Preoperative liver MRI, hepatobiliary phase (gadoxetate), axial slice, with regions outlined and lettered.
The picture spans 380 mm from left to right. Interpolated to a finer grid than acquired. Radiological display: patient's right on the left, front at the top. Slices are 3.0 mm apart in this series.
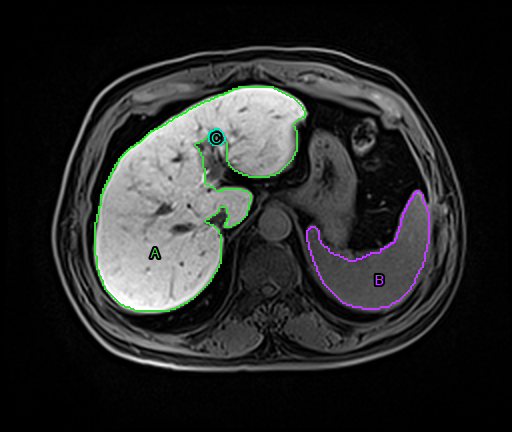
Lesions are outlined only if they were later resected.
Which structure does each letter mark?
A: liver
B: spleen
C: liver lesion (later resected)